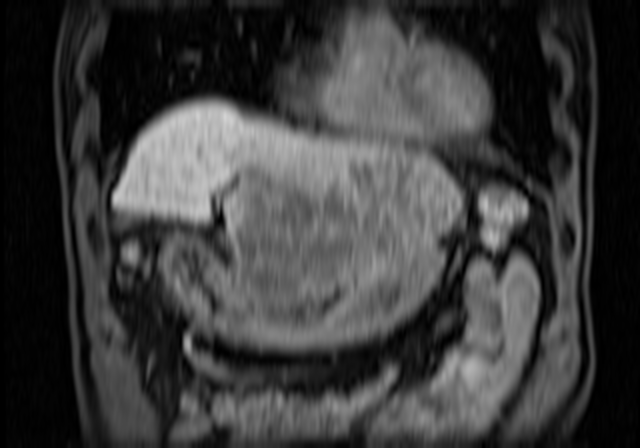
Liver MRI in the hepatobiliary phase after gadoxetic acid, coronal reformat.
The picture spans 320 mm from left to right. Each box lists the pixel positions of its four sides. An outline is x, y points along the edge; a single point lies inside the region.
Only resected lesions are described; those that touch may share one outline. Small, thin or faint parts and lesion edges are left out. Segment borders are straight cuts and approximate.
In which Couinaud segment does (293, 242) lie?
Segment III.
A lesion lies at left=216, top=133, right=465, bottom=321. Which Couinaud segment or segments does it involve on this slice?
Segment III with extension into segment II.
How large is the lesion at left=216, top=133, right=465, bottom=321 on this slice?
About 125 mm.
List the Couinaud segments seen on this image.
Segments II, III and IV.
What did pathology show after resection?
Hepatocellular carcinoma.